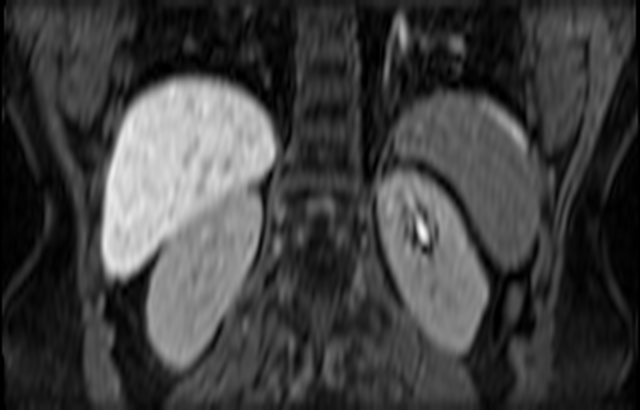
Liver MRI in the hepatobiliary phase after gadoxetic acid, coronal reformat.
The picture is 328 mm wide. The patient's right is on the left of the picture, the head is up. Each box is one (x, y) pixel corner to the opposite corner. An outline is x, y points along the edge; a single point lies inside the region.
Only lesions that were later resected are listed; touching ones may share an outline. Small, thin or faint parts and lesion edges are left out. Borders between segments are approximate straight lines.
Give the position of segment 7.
Outline 171,75 216,75 219,82 238,82 249,96 256,96 265,114 271,117 271,128 277,138 273,156 112,156 118,124 134,97 149,82 168,82.
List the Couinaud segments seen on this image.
Segments 2, 6 and 7.
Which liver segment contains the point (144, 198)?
Segment 6.
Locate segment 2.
Outline 485,103 498,103 501,109 509,110 509,114 515,117 515,121 523,131 525,141 529,145 528,149 521,149 519,143 515,142 512,136 504,135 504,124 494,121 492,110 485,108.
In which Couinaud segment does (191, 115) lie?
Segment 7.